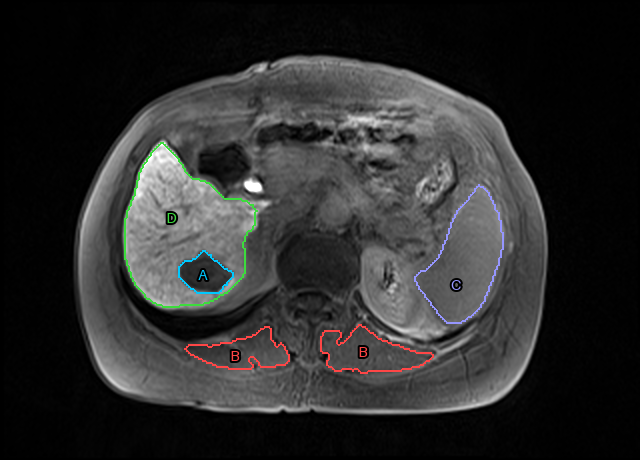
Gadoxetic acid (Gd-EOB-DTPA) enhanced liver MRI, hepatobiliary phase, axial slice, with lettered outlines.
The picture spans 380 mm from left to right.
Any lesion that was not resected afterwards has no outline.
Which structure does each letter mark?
A: liver lesion (later resected)
B: back muscle group (paraspinal)
C: spleen
D: liver